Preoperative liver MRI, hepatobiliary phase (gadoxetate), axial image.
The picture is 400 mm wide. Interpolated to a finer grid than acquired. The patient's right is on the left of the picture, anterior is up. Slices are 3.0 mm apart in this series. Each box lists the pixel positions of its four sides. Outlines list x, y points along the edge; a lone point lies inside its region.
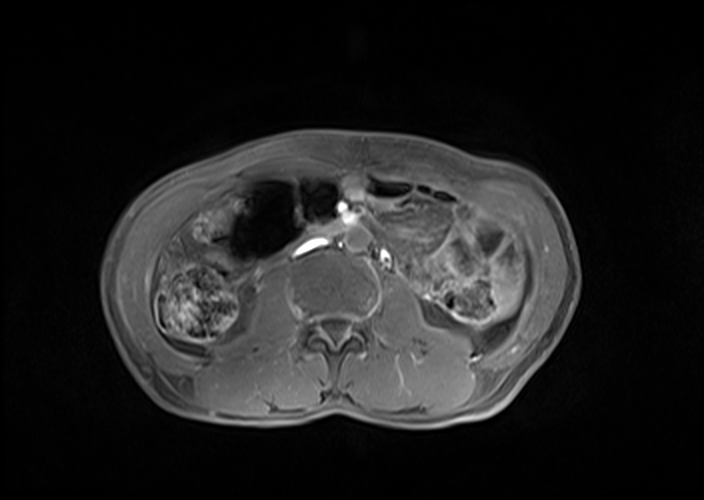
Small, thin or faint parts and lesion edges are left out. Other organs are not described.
The right back muscle group (paraspinal) occupies left=198, top=340, right=329, bottom=415. The left back muscle group (paraspinal) is seen at left=346, top=342, right=477, bottom=409.